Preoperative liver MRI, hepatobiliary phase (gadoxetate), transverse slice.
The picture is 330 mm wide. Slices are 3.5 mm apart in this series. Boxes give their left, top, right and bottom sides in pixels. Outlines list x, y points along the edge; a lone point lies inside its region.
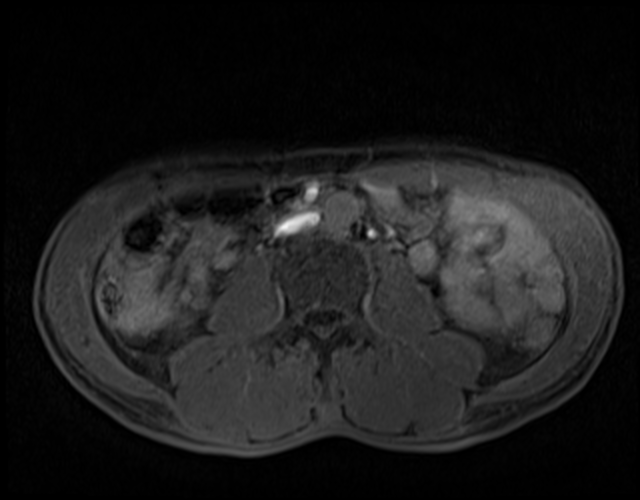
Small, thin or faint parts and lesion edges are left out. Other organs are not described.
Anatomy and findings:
- Right paraspinal musculature: (241, 397)
- Left paraspinal musculature: (382, 394)